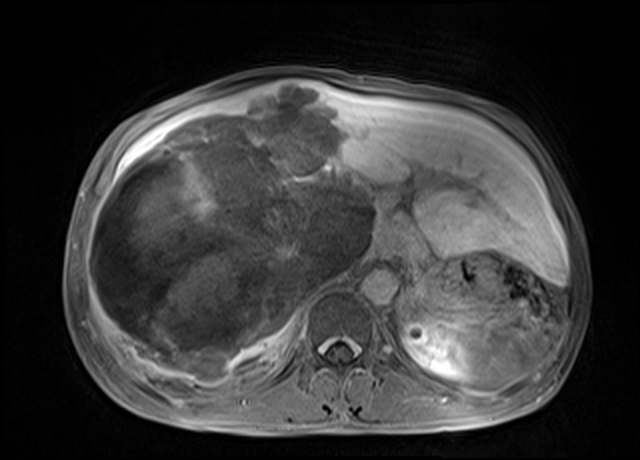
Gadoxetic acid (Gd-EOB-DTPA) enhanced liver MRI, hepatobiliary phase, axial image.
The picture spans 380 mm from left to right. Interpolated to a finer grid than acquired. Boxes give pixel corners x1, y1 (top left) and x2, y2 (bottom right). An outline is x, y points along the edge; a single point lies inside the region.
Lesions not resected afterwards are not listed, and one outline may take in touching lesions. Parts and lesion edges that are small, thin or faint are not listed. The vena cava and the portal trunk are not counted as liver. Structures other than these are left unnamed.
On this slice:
- Liver: outline 274,80 325,80 350,94 455,106 489,120 537,168 543,193 565,230 569,285 528,271 495,247 440,255 428,243 427,255 417,265 399,255 372,257 353,275 322,287 283,333 221,381 196,383 132,369 90,305 92,218 114,168 128,146 168,114
- Spleen: outline 496,326 532,332 541,330 549,338 549,349 533,367 495,389 484,389 478,385 466,363 466,348 472,342 485,344 486,334
- Lesion: outline 280,82 317,88 319,103 337,110 343,161 375,188 371,247 281,331 246,347 223,379 162,371 134,353 92,293 98,210 124,166 170,128 241,116 256,92 275,96; longest diameter 192 mm here; darker than the surrounding parenchyma